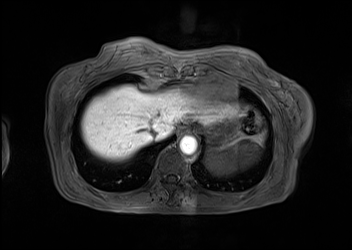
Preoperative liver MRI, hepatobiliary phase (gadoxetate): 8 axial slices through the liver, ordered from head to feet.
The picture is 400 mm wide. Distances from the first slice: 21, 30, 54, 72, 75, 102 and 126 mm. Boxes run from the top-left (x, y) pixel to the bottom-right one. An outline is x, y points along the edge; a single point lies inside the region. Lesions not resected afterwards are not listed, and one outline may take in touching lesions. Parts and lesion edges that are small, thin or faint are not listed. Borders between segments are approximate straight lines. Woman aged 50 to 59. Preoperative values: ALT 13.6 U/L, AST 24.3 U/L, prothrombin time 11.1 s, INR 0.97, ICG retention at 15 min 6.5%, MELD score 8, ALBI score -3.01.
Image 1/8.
Cuts segments I, II, IV, VII and VIII.
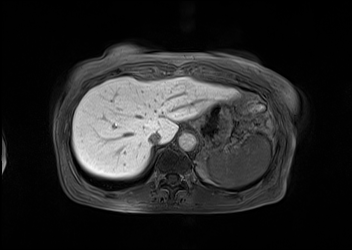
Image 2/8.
Cuts segments I, II, IV, VII and VIII.
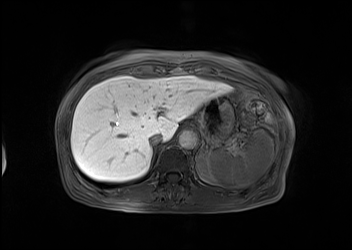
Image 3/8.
Cuts segments I, II, IV, VII and VIII.
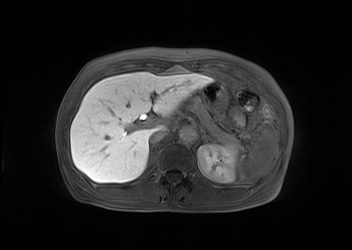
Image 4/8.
Cuts segments III, IV, V and VI.
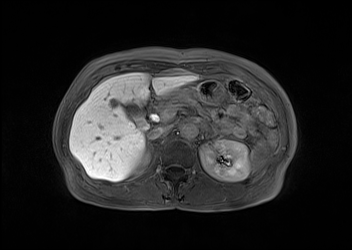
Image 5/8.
Cuts segments III, IV, V and VI. Liver lesion at (108, 97) to (119, 108), located in segment V, 14 mm across on this slice, hypointense relative to the liver.
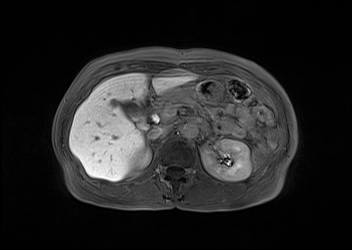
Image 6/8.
Cuts segments III, IV, V and VI. Liver lesion at (108, 98) to (119, 107), in segment V, longest diameter 14 mm here, hypointense relative to the liver.
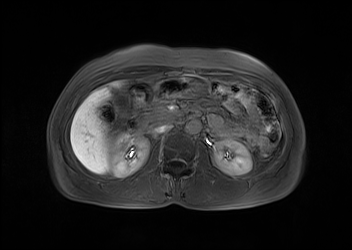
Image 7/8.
Cuts segments V and VI.
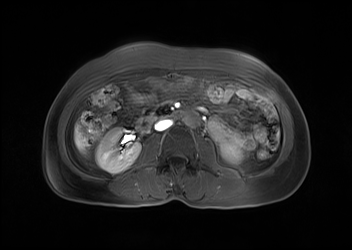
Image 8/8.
Cuts segment VI.
Impression: liver lesion in segment V, up to 14 mm across; later resected. Pathology after resection: hepatic metastasis.
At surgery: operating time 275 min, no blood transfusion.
No post-hepatectomy liver failure of grade B or C was recorded.